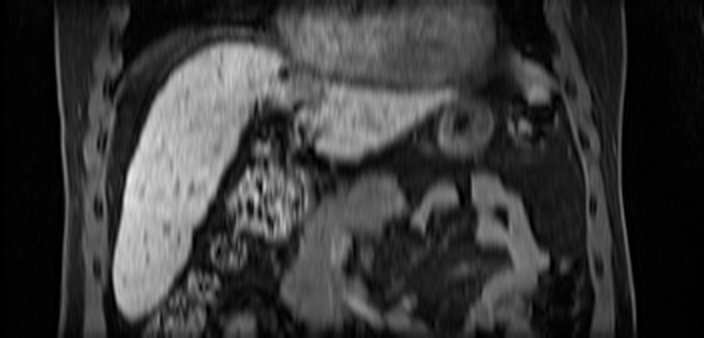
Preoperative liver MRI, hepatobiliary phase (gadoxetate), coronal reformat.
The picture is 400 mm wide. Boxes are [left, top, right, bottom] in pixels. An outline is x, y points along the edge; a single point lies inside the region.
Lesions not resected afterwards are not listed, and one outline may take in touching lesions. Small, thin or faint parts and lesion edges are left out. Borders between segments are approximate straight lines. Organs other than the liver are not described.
Segment II (left lateral section, superior): outline 311,79 316,79 319,85 345,85 347,90 386,90 389,95 454,95 455,98 439,99 437,109 425,110 423,115 316,115 310,106 332,106 334,101 326,99 324,94 311,94. Segment III (left lateral section, inferior) occupies outline 316,116 423,116 423,120 411,120 392,142 365,152 363,157 326,157 314,141 320,135 314,125. Segment IV (left medial section) occupies outline 239,116 247,117 247,125 241,128 241,135 237,146 215,147 214,143 216,138 222,137 225,132 232,132 234,130 234,122 238,120 and outline 264,48 279,59 279,79 308,79 309,93 325,96 321,104 303,110 303,106 310,104 308,99 289,99 287,114 277,115 276,101 268,99 262,88 264,75 268,72 264,67. Segment V (right anterior section, inferior) is seen at outline 139,137 214,137 215,148 235,151 221,170 205,215 191,233 183,267 148,316 127,321 116,304 112,260 122,225 126,175 140,146. Segment VIII (right anterior section, superior): outline 225,42 252,42 255,48 263,48 267,72 261,88 267,99 259,101 259,109 251,110 248,116 239,115 233,130 222,136 140,136 152,101 170,75 204,48 222,48. The liver lesion lies at [286, 79, 327, 110], lying in segment IV with extension into segment II, longest diameter 25 mm here, hypointense to the surrounding liver.